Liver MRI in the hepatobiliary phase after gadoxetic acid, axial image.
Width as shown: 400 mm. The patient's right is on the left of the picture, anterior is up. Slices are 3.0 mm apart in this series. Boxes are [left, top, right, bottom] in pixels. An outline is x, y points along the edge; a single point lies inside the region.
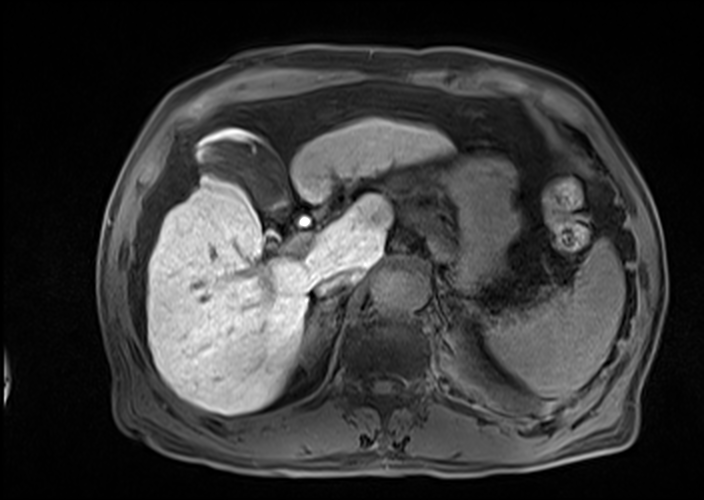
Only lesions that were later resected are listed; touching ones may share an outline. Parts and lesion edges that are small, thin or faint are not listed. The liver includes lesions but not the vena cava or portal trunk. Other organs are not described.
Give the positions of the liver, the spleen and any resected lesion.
Liver: outline 202,178 231,184 245,194 261,226 258,258 305,262 318,241 316,236 364,194 381,194 393,206 383,255 357,283 350,279 351,269 313,282 305,294 307,305 297,351 279,391 261,407 241,413 212,411 180,397 156,367 148,337 150,258 164,218 200,187 and outline 364,120 387,120 433,130 449,142 449,149 409,163 392,163 371,175 332,175 331,193 321,203 308,203 292,179 294,158 314,140. The spleen is seen at outline 598,246 611,248 619,260 623,291 613,333 595,369 579,387 566,389 563,395 542,395 500,361 492,349 492,332 524,316 563,312 580,283 586,258. The liver lesion occupies outline 366,202 385,202 387,209 391,212 391,217 383,227 366,229 358,223 356,210, longest diameter 21 mm here, hypointense relative to the liver.